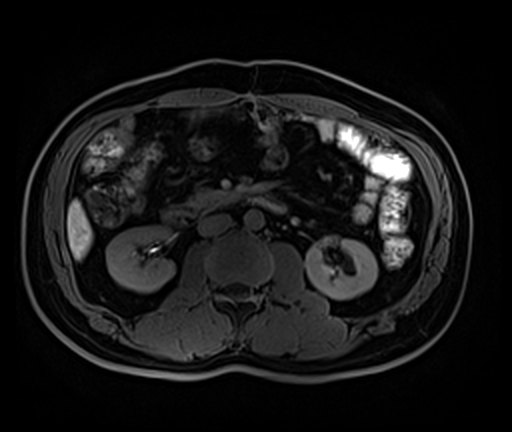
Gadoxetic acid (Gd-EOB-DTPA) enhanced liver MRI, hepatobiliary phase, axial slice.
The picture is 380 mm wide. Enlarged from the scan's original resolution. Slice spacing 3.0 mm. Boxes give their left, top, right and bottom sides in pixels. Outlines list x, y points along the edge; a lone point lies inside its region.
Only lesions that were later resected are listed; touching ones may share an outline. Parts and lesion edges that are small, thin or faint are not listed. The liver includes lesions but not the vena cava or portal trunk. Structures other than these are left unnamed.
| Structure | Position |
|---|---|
| liver | left=68, top=202, right=91, bottom=257 |
| right paraspinal muscle group | left=136, top=302, right=231, bottom=357 |
| left paraspinal muscle group | left=246, top=300, right=345, bottom=355 |